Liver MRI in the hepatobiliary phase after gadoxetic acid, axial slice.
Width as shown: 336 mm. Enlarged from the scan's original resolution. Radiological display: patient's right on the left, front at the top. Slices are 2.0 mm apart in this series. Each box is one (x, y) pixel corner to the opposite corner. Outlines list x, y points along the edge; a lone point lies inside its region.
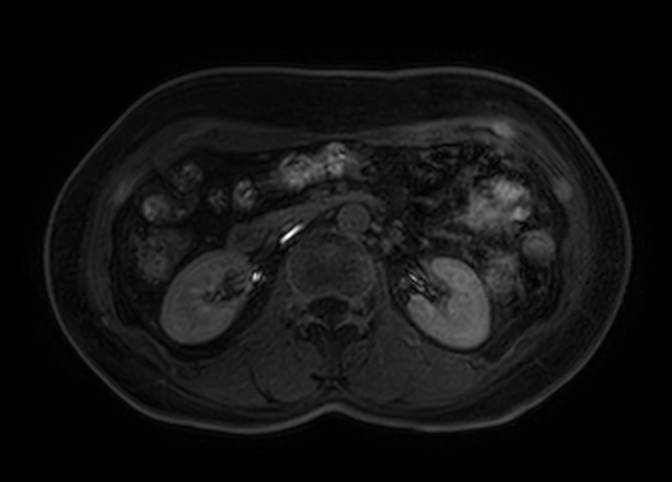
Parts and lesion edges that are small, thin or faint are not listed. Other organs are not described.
The right paraspinal muscle group (erector spinae) is seen at (198, 334) to (333, 407). The left paraspinal muscle group (erector spinae) is seen at (344, 340) to (475, 409).